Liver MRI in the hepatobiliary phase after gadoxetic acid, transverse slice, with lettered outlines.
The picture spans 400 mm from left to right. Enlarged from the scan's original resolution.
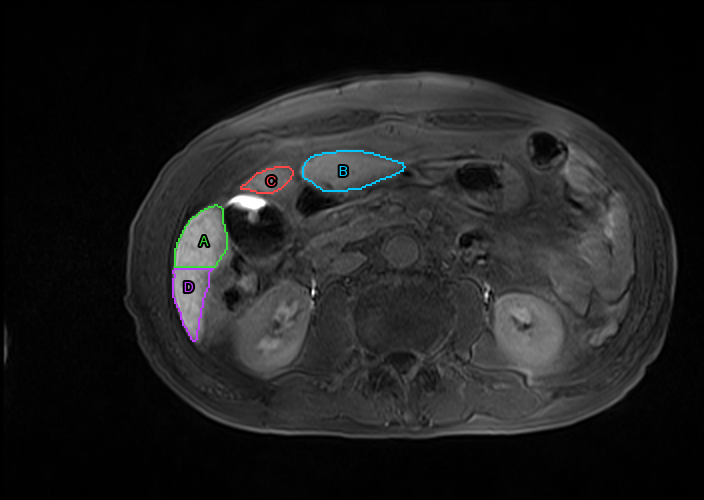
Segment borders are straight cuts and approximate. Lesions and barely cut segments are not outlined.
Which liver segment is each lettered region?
A: segment 5
B: segment 3
C: segment 4
D: segment 6